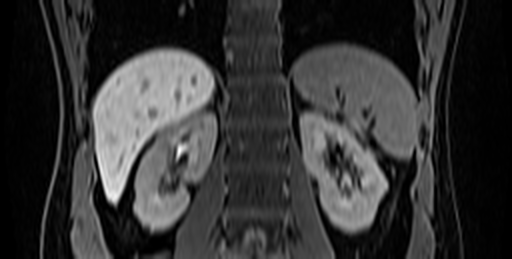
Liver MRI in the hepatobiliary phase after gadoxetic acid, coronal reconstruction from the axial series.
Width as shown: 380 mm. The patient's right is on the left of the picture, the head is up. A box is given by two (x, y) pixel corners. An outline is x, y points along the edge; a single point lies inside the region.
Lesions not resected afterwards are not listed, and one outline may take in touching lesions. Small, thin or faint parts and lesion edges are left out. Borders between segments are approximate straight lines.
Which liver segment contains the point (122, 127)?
Segment VI.
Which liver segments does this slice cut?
Segments VI and VII.
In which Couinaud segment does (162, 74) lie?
Segment VII.